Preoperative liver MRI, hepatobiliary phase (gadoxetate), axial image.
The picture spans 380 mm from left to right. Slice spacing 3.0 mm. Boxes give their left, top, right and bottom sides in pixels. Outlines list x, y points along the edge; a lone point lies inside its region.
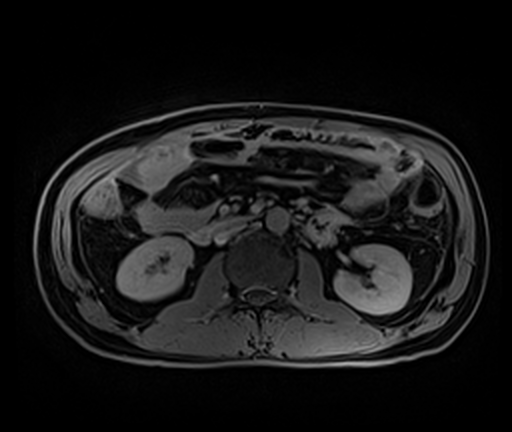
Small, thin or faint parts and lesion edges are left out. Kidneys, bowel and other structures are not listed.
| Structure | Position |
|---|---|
| right back muscle group (paraspinal) | outline (224, 316) (249, 316) (253, 320) (255, 341) (249, 344) (249, 347) (253, 348) (251, 355) (198, 355) (162, 349) (148, 345) (144, 341) (144, 332) (154, 324) (211, 324) |
| left back muscle group (paraspinal) | outline (278, 314) (282, 318) (299, 316) (306, 322) (355, 322) (362, 326) (367, 324) (379, 330) (381, 335) (377, 343) (361, 349) (301, 357) (274, 353) (272, 344) (264, 339) (262, 324) |